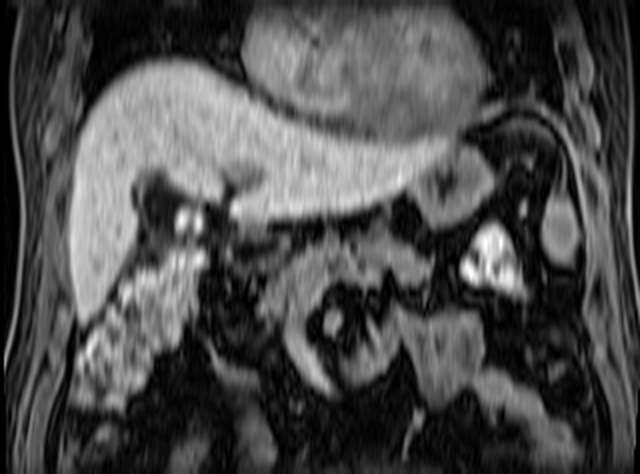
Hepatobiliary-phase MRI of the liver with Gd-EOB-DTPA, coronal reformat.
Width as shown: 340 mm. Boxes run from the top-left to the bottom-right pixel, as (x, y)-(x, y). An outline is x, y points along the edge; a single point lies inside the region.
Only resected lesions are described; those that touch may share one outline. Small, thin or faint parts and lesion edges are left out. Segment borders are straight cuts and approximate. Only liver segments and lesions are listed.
{"segment II (left lateral section, superior)": "(298, 149)", "segment III (left lateral section, inferior)": "(280, 193)", "segment IV (left medial section)": "(205, 131)", "segment V (right anterior section, inferior)": "(103, 223)", "segment VIII (right anterior section, superior)": "(119, 141)"}